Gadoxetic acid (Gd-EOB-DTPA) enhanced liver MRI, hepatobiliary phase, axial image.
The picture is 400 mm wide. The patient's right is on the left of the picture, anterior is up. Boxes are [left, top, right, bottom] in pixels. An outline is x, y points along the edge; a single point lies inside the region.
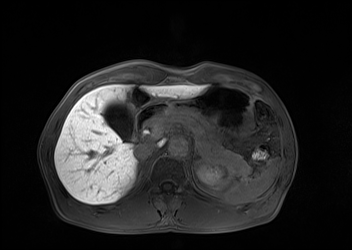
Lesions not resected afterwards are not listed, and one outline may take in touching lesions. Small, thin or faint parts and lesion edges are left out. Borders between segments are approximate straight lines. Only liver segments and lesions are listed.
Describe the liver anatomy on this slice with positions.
S3 lies at [144, 85, 204, 97]. S4 lies at outline 107,85 125,85 128,86 128,89 125,92 124,98 122,100 109,102 105,105 92,92 92,91 97,88 106,86. S5 is seen at [55, 92, 132, 152]. S6 occupies [54, 150, 135, 203].
No lesion that was later resected is cut by this slice.